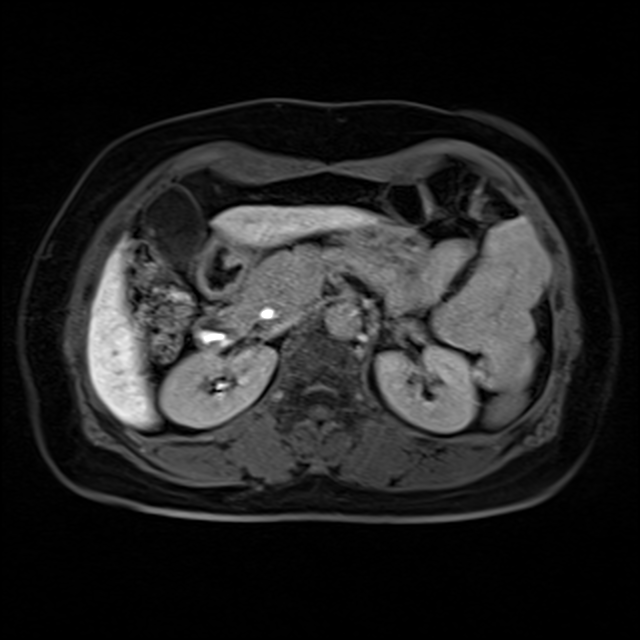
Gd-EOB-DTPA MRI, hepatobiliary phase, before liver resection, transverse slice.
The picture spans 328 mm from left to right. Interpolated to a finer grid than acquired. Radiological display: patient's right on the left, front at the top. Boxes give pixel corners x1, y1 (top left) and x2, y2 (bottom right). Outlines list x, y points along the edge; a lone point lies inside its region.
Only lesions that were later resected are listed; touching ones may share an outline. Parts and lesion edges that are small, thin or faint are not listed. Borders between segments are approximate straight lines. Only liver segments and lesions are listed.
S3 occupies outline 236,204 353,206 371,210 381,221 341,231 304,233 275,245 238,245 210,227 214,216. S5 is seen at outline 122,234 127,234 123,299 131,312 135,347 88,349 88,320 96,301 100,270. S6: outline 116,348 139,350 145,389 159,418 155,429 140,431 128,427 104,405 92,387 86,369 86,350.
No resected lesion lies on this slice.